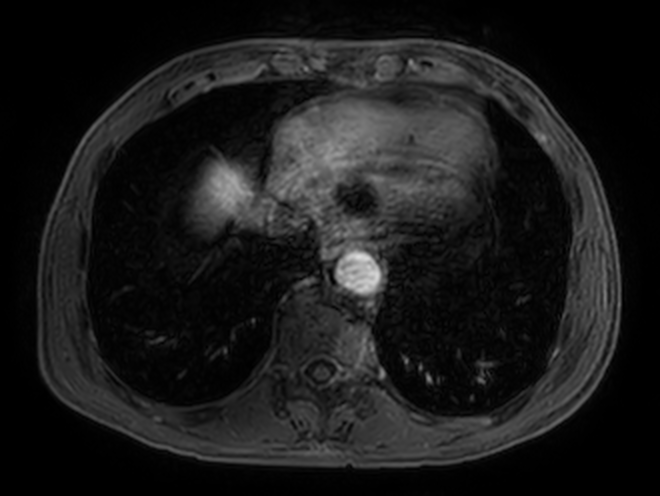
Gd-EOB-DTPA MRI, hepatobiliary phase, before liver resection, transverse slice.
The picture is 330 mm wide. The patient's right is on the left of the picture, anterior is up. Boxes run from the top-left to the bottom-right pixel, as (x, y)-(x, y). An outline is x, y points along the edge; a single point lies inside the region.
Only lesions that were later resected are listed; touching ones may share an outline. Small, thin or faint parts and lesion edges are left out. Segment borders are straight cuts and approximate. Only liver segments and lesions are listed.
Anatomy and findings:
- Segment IV: (224, 179)
- Segment VIII: (213, 204)